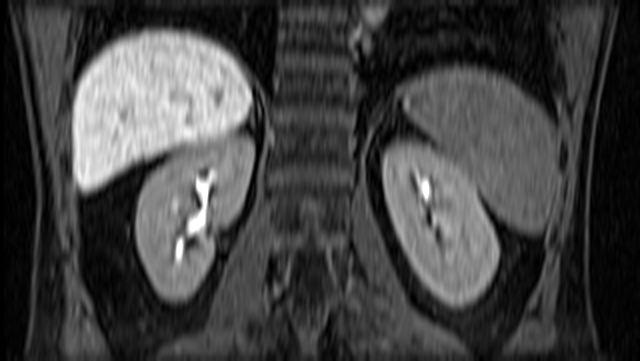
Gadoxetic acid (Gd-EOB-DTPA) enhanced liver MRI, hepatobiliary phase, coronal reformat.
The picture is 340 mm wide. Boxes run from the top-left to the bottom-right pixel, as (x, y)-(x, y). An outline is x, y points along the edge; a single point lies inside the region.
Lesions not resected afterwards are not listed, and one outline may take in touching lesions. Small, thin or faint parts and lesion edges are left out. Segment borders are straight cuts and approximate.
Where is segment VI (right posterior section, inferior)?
Outline (74, 113) (245, 113) (245, 117) (228, 134) (215, 134) (212, 140) (181, 140) (178, 146) (155, 151) (152, 157) (137, 157) (134, 163) (119, 168) (111, 179) (105, 179) (96, 191) (83, 191) (74, 173).
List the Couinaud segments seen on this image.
Segments VI and VII.
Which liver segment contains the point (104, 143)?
Segment VI (right posterior section, inferior).
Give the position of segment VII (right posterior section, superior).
(74, 28)-(249, 112).